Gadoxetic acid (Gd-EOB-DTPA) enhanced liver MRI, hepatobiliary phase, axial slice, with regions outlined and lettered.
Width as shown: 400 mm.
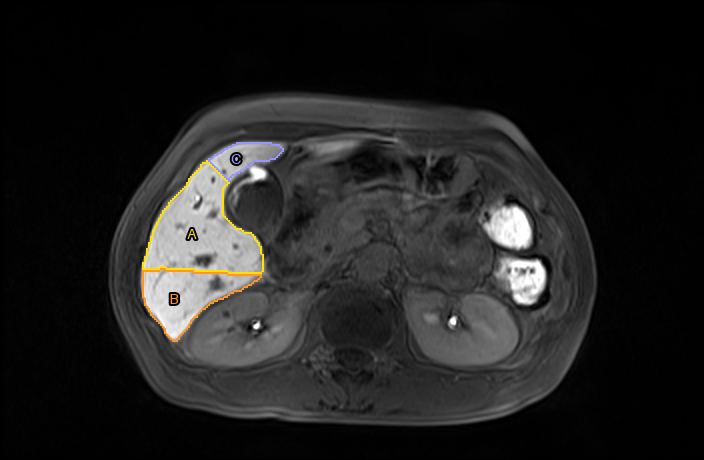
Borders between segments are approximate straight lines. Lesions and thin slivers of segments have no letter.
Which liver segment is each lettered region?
A: segment V
B: segment VI
C: segment IV